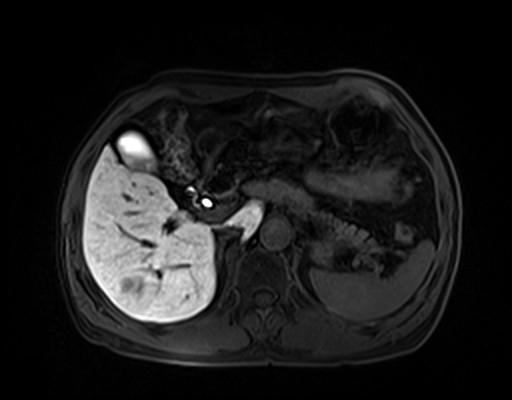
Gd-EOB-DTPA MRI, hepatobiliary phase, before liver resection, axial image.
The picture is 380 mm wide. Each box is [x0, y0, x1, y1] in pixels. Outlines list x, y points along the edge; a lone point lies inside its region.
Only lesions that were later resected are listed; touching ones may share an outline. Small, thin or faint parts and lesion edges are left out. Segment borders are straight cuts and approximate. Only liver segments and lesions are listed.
On this slice:
- Segment I: outline 250,202 257,202 259,204 259,207 261,208 261,221 249,237 244,237 244,230 237,225 230,225 228,220 238,210 241,210
- Segment V: outline 104,148 109,148 115,161 130,172 155,178 165,188 165,193 175,204 177,211 190,222 205,224 211,235 97,261 86,261 86,192
- Segment VI: outline 204,236 211,236 213,242 213,293 205,307 183,319 148,321 128,315 106,295 94,279 88,265 88,262
- Liver lesion: outline 124,274 139,274 140,276 143,276 143,279 145,280 145,295 143,296 143,299 134,301 133,299 126,299 120,295 120,292 118,291 118,280 120,279 120,276 123,276; lying in segment VI; longest diameter 24 mm here